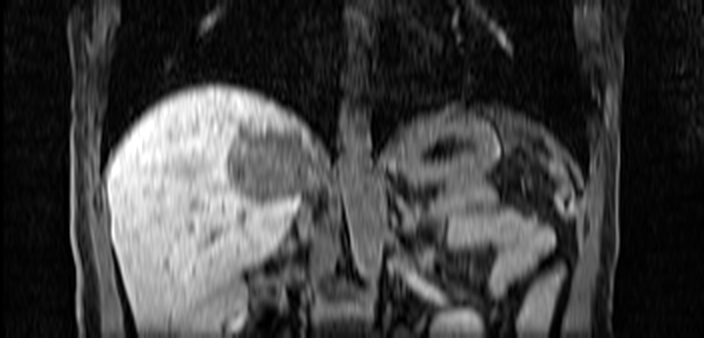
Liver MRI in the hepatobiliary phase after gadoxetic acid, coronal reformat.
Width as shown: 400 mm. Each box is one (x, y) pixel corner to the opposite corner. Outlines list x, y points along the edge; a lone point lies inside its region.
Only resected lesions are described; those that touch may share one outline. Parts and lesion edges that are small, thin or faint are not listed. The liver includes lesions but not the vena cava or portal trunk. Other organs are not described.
The liver lies at outline 198,85 229,85 231,90 270,100 279,111 292,116 323,154 323,178 314,179 310,189 297,191 299,204 273,252 256,263 247,263 224,284 209,289 187,312 173,337 138,337 112,236 110,170 118,149 143,116 171,95 196,90. The liver lesion is seen at outline 277,121 292,121 309,138 309,146 315,154 309,159 315,165 313,178 308,179 290,200 249,205 230,188 226,154 235,132 266,132, measuring 54 mm on this slice, darker than the surrounding parenchyma.